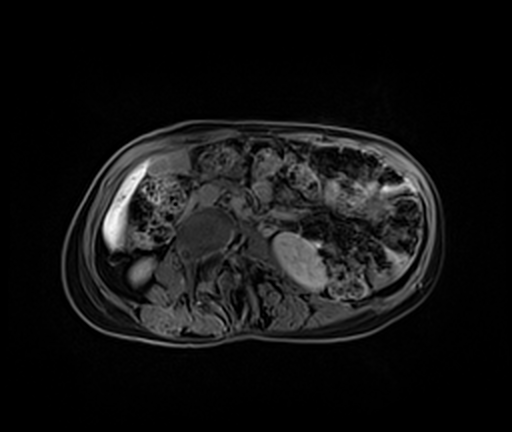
Liver MRI in the hepatobiliary phase after gadoxetic acid, transverse slice.
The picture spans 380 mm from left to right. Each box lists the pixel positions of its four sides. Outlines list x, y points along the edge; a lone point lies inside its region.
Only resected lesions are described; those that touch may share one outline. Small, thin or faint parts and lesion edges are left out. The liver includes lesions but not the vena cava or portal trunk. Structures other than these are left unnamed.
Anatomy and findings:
- Liver: outline (140, 166) (145, 166) (145, 171) (123, 206) (123, 215) (121, 216) (121, 227) (119, 228) (119, 235) (117, 236) (117, 243) (115, 245) (110, 245) (106, 239) (106, 234) (104, 233) (104, 222) (106, 221) (108, 210) (110, 209) (118, 190) (122, 187) (122, 184)
- Paraspinal muscle group (erector spinae): outline (208, 300) (219, 304) (229, 320) (223, 333) (196, 333) (182, 327) (179, 337) (162, 337) (142, 321) (146, 306) (164, 310) (171, 306) (172, 312) (178, 306) (187, 306) (188, 312) (197, 306) (209, 314) and outline (246, 286) (251, 286) (251, 289) (257, 298) (259, 315) (257, 316) (257, 321) (255, 323) (250, 323) (250, 318) (252, 317) (252, 306) (248, 301) and outline (266, 282) (281, 292) (282, 302) (284, 294) (304, 302) (310, 296) (323, 296) (349, 302) (351, 311) (329, 325) (306, 327) (318, 309) (310, 305) (297, 331) (272, 331) (268, 329) (272, 316) (258, 295) (258, 284)
No resected lesion lies on this slice.